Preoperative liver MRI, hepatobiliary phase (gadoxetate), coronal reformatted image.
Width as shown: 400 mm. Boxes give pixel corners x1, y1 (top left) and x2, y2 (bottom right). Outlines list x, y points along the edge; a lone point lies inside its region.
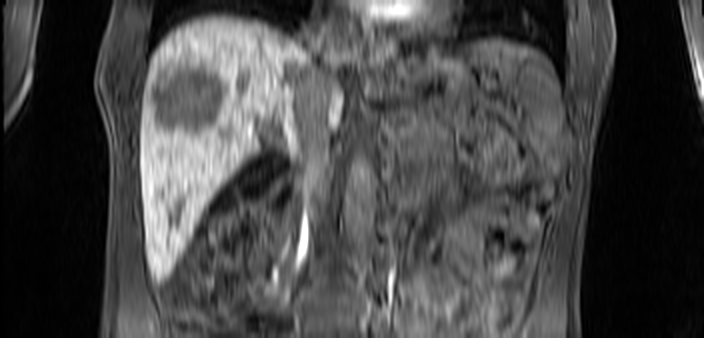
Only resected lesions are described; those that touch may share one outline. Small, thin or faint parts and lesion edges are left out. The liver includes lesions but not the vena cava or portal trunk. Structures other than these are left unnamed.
Liver: outline 216,11 262,21 303,54 291,70 291,125 301,146 290,157 284,122 261,126 255,133 261,138 257,151 243,157 221,180 195,223 189,246 173,265 173,273 164,284 153,284 144,246 140,172 142,101 150,64 160,43 177,26 197,16 214,16 and outline 332,85 337,85 343,96 341,114 336,126 331,126 328,120 328,96. The spleen is seen at outline 523,69 542,69 553,80 555,93 559,96 561,120 552,152 541,152 532,141 528,107 520,93. The lesion is seen at outline 185,58 204,58 213,64 221,80 223,104 217,112 215,125 202,136 197,136 194,131 165,131 162,126 154,125 156,96 150,91 156,83 156,75 168,74, longest diameter 48 mm here, hypointense to the surrounding liver.